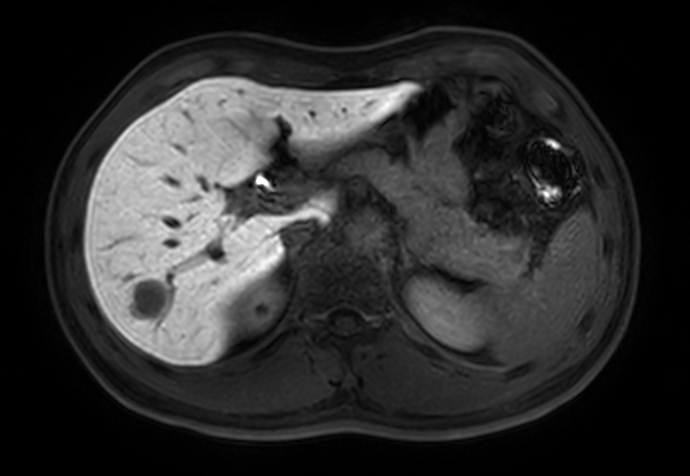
Gadoxetic acid (Gd-EOB-DTPA) enhanced liver MRI, hepatobiliary phase, axial image.
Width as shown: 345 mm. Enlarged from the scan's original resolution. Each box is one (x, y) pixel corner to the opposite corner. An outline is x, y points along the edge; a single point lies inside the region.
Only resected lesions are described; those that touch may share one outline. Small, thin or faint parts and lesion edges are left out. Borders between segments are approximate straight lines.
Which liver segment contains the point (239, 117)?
Segment 4.
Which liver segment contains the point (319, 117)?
Segment 3.
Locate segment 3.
Outline 396,84 413,86 401,105 335,143 312,145 298,141 292,126 280,115 280,88 365,90.
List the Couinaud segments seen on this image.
Segments 1, 3, 4, 5 and 6.
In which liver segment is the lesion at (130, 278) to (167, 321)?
Segment 6.
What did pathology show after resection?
Hepatocellular carcinoma.